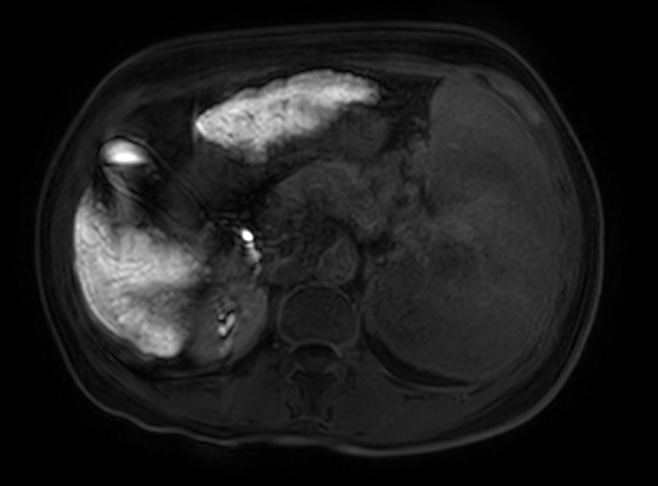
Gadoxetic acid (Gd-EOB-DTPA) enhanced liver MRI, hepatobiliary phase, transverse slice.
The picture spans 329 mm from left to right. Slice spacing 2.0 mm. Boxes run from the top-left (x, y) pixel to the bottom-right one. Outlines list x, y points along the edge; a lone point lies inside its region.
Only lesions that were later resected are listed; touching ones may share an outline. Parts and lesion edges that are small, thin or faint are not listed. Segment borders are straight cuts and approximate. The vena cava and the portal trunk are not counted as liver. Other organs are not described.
{"liver": "outline 86,190 112,228 126,234 159,236 166,244 185,248 197,258 201,268 199,287 166,287 152,291 145,302 158,320 181,336 173,353 144,351 131,337 112,331 88,305 74,255 74,214 and outline 308,72 359,76 377,90 381,103 356,101 346,105 323,127 278,135 269,144 263,163 248,163 239,151 206,139 196,127 196,122 220,102 229,102 248,90 259,90 274,80", "spleen": "(366, 78) to (561, 373)"}
This slice passes through no resected lesion.